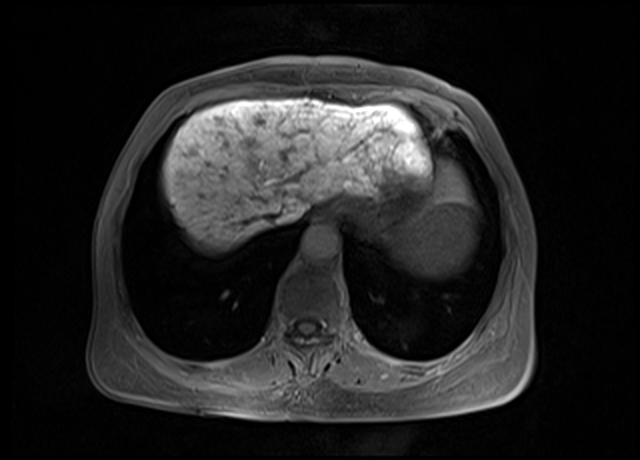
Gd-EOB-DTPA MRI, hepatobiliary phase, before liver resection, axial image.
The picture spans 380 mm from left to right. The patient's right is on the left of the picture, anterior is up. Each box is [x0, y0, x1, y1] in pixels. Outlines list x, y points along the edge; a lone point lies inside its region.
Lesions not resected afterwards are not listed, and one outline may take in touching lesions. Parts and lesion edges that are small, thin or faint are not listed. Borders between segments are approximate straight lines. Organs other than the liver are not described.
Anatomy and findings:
- S1: (290, 208)
- S2: (332, 148)
- S4: (244, 143)
- S7: (219, 235)
- S8: (197, 195)